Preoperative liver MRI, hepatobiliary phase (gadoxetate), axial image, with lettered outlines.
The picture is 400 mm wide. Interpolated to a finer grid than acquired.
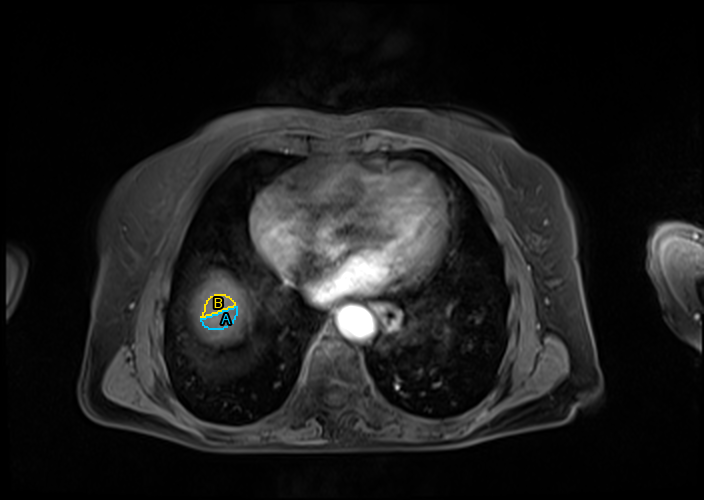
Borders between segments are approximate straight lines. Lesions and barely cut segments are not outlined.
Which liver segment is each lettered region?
A: segment VII
B: segment VIII